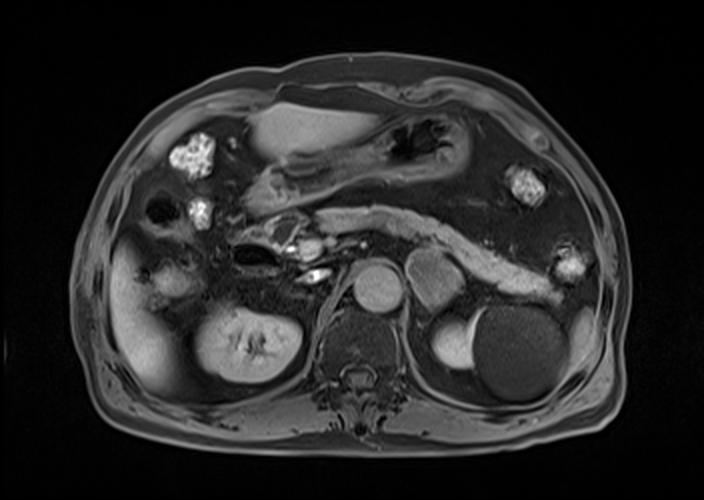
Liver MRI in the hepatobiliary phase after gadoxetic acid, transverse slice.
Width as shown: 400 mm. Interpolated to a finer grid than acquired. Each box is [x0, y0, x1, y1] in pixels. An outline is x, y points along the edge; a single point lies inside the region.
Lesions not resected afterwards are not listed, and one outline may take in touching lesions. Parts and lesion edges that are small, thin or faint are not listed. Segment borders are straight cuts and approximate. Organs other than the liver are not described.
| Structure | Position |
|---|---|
| S3 | outline 278,102 320,110 365,112 377,118 377,125 361,137 327,149 270,151 258,141 258,126 264,110 |
| S5 | outline 120,242 129,248 135,264 135,283 141,294 141,309 151,312 165,331 114,335 110,323 110,284 114,252 |
| S6 | outline 158,332 167,334 173,356 173,381 165,393 152,393 146,389 114,339 114,336 |
No lesion that was later resected is cut by this slice.